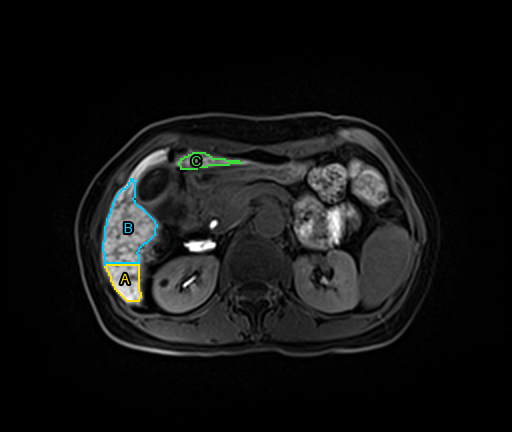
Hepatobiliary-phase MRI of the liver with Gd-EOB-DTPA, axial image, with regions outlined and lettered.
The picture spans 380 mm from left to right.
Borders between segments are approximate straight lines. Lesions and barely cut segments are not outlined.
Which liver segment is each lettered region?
A: segment VI
B: segment V
C: segment III